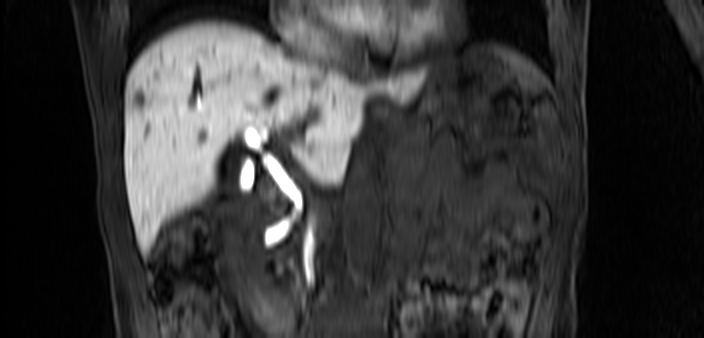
Gd-EOB-DTPA MRI, hepatobiliary phase, before liver resection, coronal reformatted image.
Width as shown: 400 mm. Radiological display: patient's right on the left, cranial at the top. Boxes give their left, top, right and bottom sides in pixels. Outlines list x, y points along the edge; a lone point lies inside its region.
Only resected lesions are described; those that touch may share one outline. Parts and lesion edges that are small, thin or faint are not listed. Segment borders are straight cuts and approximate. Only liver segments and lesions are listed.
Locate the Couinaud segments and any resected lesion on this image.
Segment 1 is seen at left=292, top=121, right=351, bottom=184. Segment 2 occupies left=310, top=69, right=425, bottom=126. Segment 4 occupies outline (276, 53) (289, 63) (302, 63) (305, 69) (314, 69) (321, 75) (309, 85) (315, 91) (317, 104) (283, 128) (284, 142) (253, 142) (253, 137) (264, 135) (254, 122) (268, 109) (266, 101) (270, 98) (270, 85) (276, 83). Segment 5 lies at outline (124, 137) (250, 137) (251, 141) (228, 142) (217, 165) (217, 183) (211, 186) (209, 194) (201, 194) (190, 205) (171, 210) (169, 220) (161, 223) (149, 252) (140, 252) (126, 183). Segment 8 occupies left=124, top=16, right=275, bottom=137. The focal liver lesion occupies left=134, top=90, right=145, bottom=105, lying in segment 8, measuring 10 mm on this slice, hypointense to the surrounding liver.